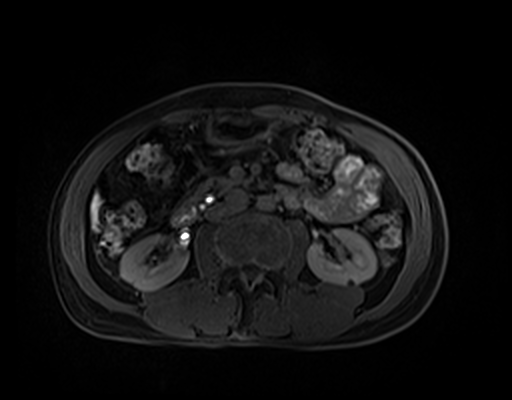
Gadoxetic acid (Gd-EOB-DTPA) enhanced liver MRI, hepatobiliary phase, axial image.
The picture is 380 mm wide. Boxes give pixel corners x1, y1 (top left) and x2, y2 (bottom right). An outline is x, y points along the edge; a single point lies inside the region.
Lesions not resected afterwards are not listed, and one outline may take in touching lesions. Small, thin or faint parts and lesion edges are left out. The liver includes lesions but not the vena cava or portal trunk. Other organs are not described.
{"right paraspinal muscle group": "x1=144 y1=288 x2=241 y2=337", "left paraspinal muscle group": "x1=254 y1=288 x2=353 y2=337"}
This slice passes through no resected lesion.